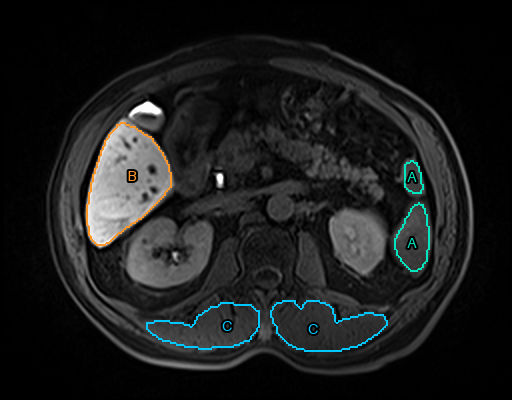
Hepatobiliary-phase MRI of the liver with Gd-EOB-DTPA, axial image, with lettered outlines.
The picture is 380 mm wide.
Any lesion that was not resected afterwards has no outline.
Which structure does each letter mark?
A: spleen
B: liver
C: paraspinal musculature